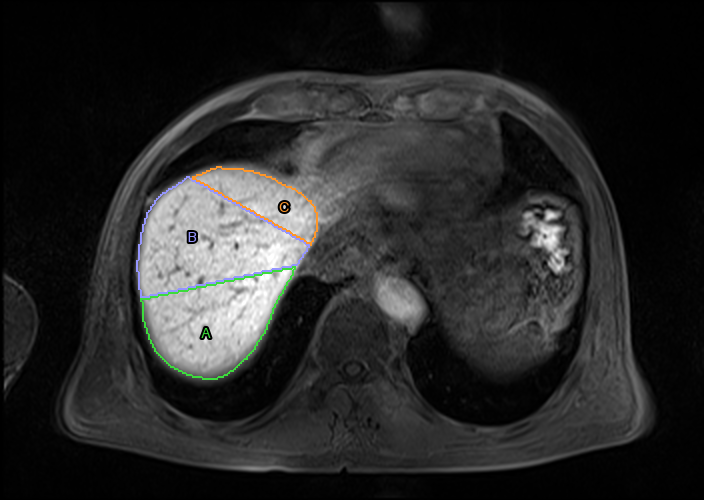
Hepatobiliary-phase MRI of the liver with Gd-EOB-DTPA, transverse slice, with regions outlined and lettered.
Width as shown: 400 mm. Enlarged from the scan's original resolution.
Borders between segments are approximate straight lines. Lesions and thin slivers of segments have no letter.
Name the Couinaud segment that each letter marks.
A: segment VII
B: segment VIII
C: segment IV